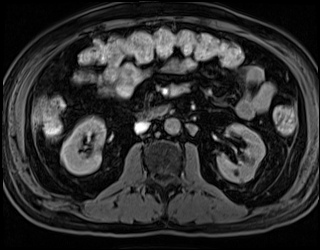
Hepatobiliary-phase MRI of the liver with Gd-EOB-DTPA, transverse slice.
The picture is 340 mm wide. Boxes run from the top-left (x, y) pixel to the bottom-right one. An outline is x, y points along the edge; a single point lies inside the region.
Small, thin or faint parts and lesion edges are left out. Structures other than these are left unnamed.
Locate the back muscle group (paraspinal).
The right back muscle group (paraspinal) lies at (85, 193) to (160, 222). The left back muscle group (paraspinal) is seen at (169, 191) to (246, 222).